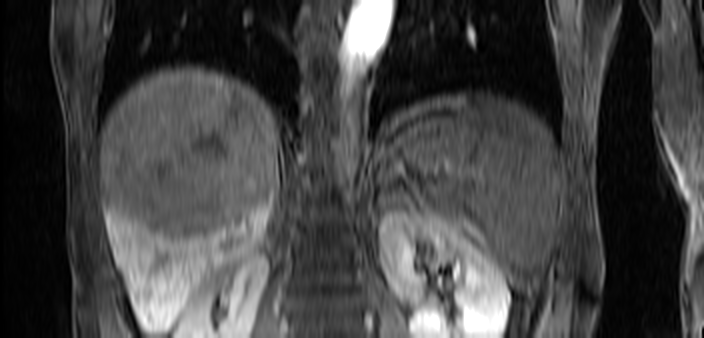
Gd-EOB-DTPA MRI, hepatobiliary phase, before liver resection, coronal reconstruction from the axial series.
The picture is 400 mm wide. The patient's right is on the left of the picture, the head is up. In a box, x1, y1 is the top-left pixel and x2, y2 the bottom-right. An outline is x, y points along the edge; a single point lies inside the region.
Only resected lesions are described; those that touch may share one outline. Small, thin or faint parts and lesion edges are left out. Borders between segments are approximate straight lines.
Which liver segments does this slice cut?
Couinaud segments VI and VII.
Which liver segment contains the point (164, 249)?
Couinaud segment VI.
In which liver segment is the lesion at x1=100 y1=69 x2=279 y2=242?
Couinaud segment VII with extension into Couinaud segment VI.
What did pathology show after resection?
Hepatocellular carcinoma.